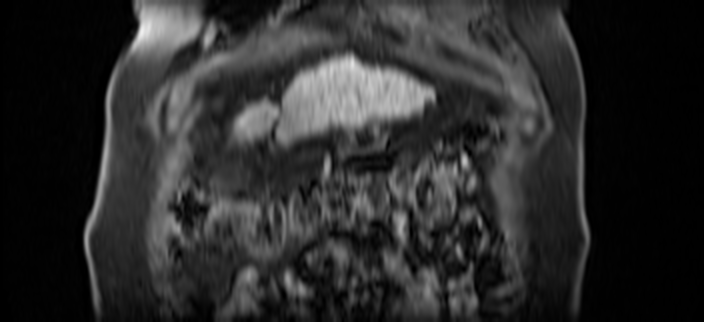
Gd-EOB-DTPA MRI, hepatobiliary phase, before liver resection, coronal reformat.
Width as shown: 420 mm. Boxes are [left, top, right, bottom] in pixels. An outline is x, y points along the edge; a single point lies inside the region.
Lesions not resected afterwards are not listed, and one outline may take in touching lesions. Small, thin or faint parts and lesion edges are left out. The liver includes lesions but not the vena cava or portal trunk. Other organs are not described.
The liver occupies [232, 101, 277, 140] and [276, 55, 433, 145].
No lesion that was later resected is cut by this slice.